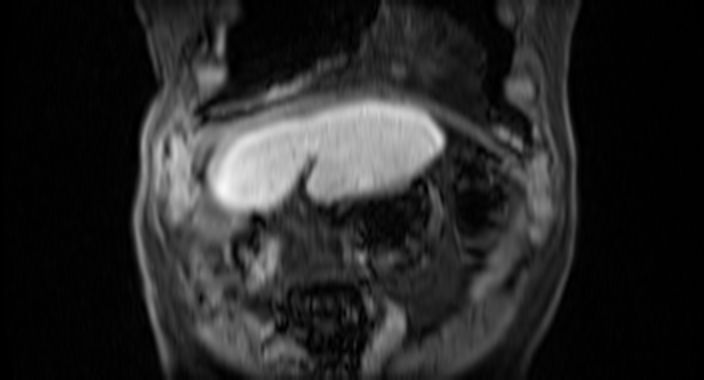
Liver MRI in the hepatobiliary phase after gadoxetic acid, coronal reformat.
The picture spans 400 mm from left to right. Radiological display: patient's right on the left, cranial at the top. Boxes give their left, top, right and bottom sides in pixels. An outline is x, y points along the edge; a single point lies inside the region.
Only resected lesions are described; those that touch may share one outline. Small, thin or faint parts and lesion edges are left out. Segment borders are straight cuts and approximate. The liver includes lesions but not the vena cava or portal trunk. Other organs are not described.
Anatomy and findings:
- Liver: outline (353, 100) (417, 106) (441, 133) (441, 146) (407, 178) (395, 178) (392, 184) (379, 184) (376, 189) (337, 194) (334, 200) (317, 200) (310, 193) (314, 157) (307, 159) (295, 183) (272, 205) (225, 205) (218, 199) (212, 180) (220, 159) (237, 137) (268, 127) (271, 121) (314, 116) (328, 106) (350, 106)
No lesion that was later resected is cut by this slice.